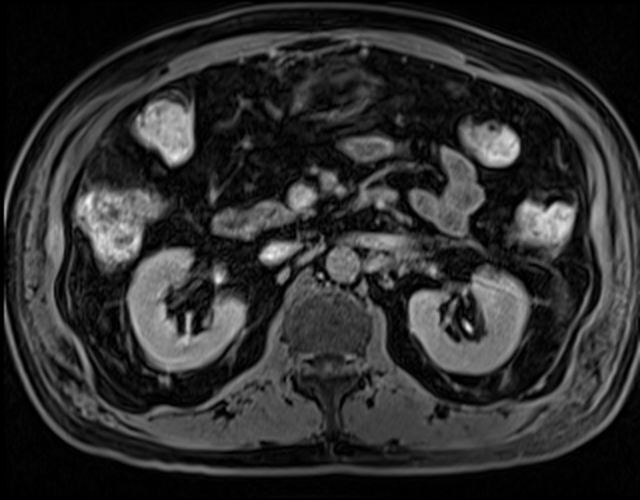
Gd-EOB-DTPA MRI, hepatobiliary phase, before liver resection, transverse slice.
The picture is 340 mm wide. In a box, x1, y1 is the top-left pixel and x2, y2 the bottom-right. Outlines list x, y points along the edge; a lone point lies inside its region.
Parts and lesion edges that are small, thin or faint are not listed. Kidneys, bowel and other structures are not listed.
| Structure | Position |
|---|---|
| right back muscle group (paraspinal) | outline 268,386 287,388 315,402 321,414 319,431 287,443 260,439 239,445 200,445 156,435 152,429 156,422 166,418 209,414 212,418 229,420 234,415 234,406 243,404 252,392 |
| left back muscle group (paraspinal) | outline 374,378 397,382 408,392 431,400 432,416 445,418 452,410 469,410 501,414 511,423 499,435 469,443 426,443 402,441 397,437 368,443 346,429 342,406 |